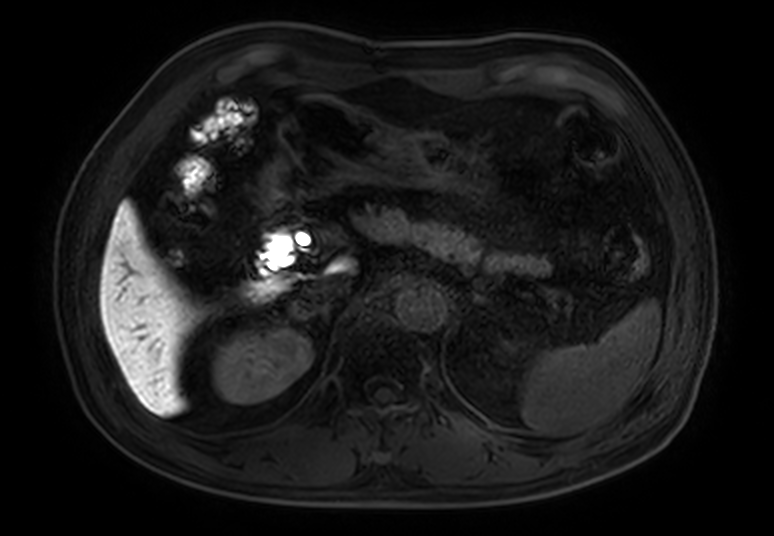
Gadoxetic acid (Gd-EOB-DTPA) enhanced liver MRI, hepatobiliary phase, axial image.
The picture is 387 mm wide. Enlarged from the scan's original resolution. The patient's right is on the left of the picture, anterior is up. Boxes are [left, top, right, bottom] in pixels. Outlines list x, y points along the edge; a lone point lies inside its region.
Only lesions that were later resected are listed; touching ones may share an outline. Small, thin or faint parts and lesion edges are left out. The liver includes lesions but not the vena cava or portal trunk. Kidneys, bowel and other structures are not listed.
The liver occupies [102, 198, 197, 415]. The spleen occupies outline 646,298 651,298 659,310 657,337 647,369 619,407 614,407 607,417 596,419 583,429 566,431 565,435 540,431 524,423 522,384 534,360 540,354 557,352 558,348 595,346.
No lesion that was later resected is cut by this slice.